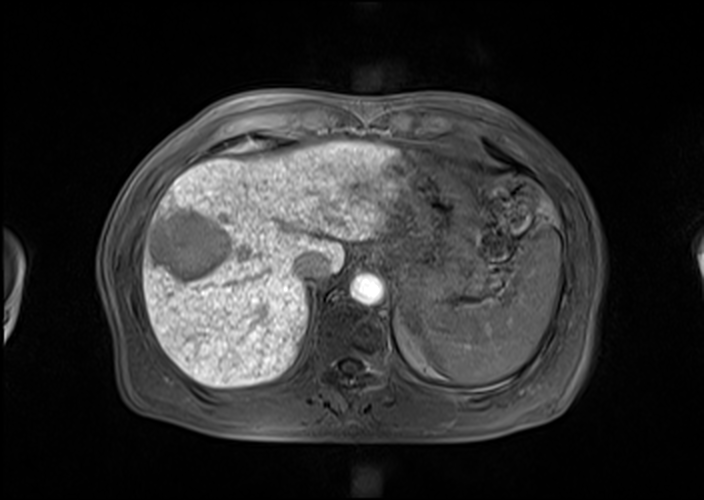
Liver MRI in the hepatobiliary phase after gadoxetic acid, axial slice.
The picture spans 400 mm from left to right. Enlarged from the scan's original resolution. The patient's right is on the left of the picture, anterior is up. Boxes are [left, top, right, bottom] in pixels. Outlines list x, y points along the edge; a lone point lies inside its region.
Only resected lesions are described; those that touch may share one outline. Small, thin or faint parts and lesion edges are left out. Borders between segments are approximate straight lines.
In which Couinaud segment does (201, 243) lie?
Segment VIII.
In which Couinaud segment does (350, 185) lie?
Segment II.
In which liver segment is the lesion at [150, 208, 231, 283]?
Segment VIII.
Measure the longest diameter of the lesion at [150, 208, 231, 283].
About 48 mm.
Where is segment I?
Outline 308,238 329,238 330,240 337,240 343,246 343,263 341,264 341,267 337,271 334,271 330,267 328,260 321,253 302,249 302,242.
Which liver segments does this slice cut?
Segments I, II, IV, VII and VIII.
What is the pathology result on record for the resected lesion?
Hepatocellular carcinoma.